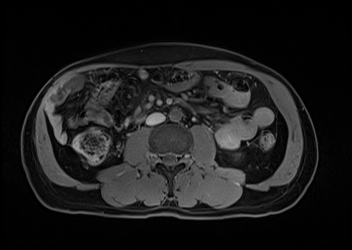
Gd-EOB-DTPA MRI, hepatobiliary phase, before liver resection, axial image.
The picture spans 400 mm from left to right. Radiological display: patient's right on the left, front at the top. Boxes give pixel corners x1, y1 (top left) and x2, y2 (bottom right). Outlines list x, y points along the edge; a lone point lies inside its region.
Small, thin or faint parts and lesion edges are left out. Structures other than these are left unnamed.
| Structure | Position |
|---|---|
| right paraspinal musculature | x1=102 y1=166 x2=166 y2=206 |
| left paraspinal musculature | x1=174 y1=166 x2=241 y2=207 |